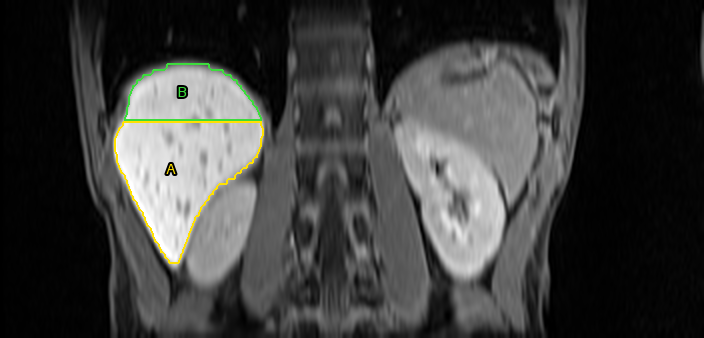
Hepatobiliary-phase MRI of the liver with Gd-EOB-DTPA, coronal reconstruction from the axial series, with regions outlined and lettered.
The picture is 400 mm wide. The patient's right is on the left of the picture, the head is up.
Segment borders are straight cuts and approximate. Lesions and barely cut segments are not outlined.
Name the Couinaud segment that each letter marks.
A: segment VI
B: segment VII